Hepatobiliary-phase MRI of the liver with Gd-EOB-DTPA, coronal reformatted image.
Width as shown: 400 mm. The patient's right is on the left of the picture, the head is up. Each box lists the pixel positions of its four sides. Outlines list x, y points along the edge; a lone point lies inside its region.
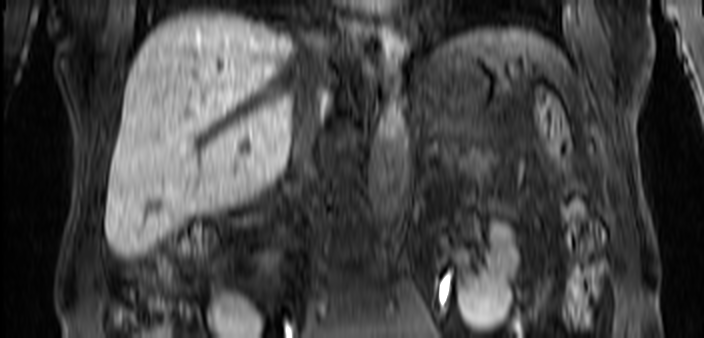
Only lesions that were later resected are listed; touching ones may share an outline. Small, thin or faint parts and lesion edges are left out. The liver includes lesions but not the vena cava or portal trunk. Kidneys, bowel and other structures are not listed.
Liver: left=106, top=11, right=293, bottom=252.
No lesion that was later resected is cut by this slice.